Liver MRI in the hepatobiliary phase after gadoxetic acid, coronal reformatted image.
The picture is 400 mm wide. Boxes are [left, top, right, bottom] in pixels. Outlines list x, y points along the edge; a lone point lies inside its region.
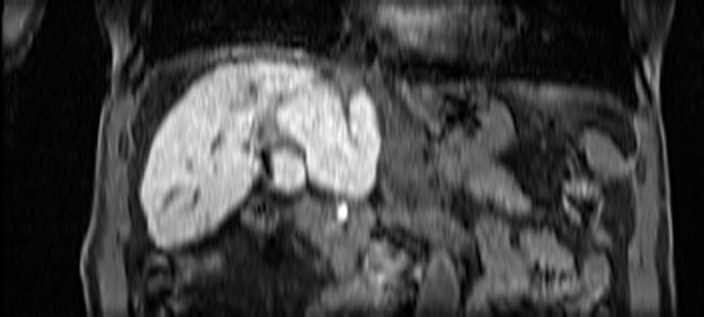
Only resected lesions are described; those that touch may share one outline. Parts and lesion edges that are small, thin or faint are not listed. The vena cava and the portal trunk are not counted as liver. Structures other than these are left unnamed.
The liver occupies [142, 53, 379, 247]. The spleen lies at [586, 132, 627, 173].